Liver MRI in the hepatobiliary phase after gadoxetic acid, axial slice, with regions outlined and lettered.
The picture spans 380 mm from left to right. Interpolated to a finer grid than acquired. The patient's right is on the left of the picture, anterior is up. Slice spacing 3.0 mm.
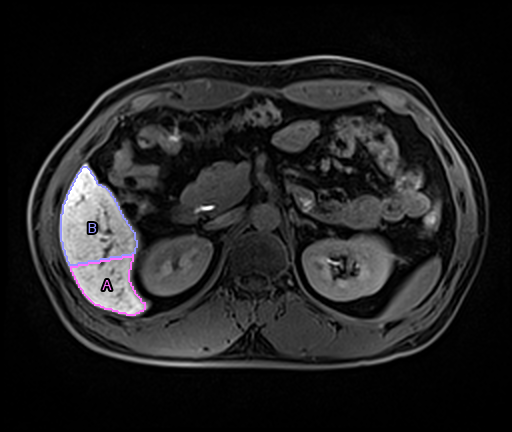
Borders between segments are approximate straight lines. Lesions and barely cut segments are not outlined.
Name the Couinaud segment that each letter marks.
A: segment 6
B: segment 5